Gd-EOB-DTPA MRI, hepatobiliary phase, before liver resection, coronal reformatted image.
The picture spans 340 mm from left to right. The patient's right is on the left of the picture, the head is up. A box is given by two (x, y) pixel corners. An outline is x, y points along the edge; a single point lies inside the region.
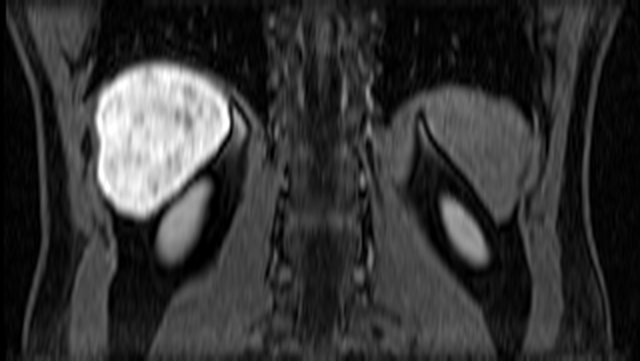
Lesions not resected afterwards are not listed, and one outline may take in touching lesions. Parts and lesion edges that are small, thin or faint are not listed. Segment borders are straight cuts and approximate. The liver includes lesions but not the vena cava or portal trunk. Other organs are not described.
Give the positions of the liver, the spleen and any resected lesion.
The liver occupies (98, 62)-(227, 213). The spleen occupies (424, 90)-(527, 213).
No lesion that was later resected is cut by this slice.